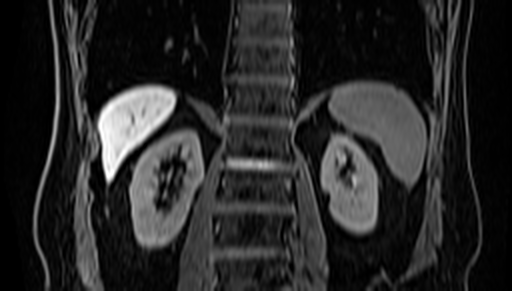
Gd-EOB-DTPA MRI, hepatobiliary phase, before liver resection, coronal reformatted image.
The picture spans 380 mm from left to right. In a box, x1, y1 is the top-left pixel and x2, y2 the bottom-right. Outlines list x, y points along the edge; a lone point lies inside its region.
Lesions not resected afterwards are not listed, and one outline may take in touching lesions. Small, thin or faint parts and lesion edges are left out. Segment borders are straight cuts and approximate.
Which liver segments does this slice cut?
Segments VI and VII.
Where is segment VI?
Outline 103,109 171,109 157,128 153,128 139,144 135,144 121,158 109,180 104,172 102,138 98,128.
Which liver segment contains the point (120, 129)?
Segment VI.
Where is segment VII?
Outline 141,85 160,85 163,89 170,89 175,103 171,108 106,108 108,102 121,93 126,93 129,89 138,89.